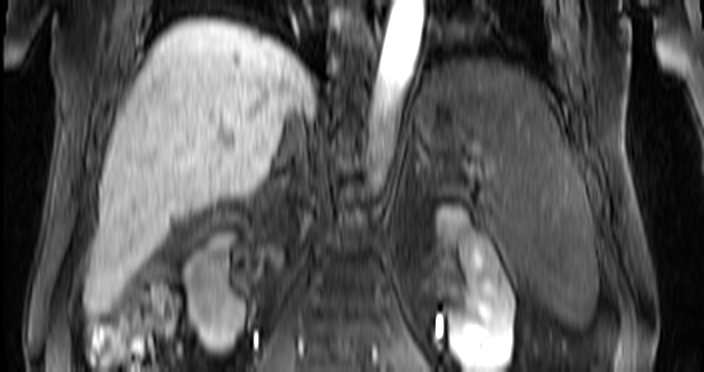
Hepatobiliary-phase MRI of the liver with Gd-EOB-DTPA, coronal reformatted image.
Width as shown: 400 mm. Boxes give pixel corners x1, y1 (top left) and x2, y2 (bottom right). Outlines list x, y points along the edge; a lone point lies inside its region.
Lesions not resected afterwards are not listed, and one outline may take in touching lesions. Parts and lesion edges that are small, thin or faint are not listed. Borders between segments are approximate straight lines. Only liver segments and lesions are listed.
S1 occupies x1=302 y1=87 x2=317 y2=121. S6: outline 123,110 284,110 285,120 269,172 255,190 209,202 184,220 173,220 171,236 127,280 113,306 103,307 98,319 87,319 82,297 100,219 102,170. S7 is seen at x1=124 y1=17 x2=311 y2=110.